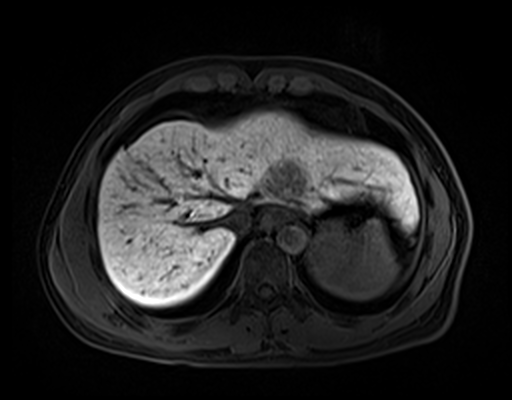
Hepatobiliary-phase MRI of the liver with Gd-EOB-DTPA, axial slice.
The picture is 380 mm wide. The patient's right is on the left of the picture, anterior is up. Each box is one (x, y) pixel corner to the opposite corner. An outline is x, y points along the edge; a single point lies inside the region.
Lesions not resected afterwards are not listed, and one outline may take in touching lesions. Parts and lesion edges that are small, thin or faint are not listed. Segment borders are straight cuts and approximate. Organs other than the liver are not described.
Couinaud segment II lies at outline 266,112 287,114 316,134 365,142 391,152 413,190 417,210 413,225 402,223 388,192 375,185 345,199 326,199 323,207 311,211 299,203 264,201 259,191 248,195 228,126. Couinaud segment IV: outline 180,120 199,124 208,130 229,130 239,158 247,194 245,197 222,201 198,193 130,149 130,146 148,130 164,122. Couinaud segment VII lies at outline 184,228 197,228 202,232 223,228 233,234 233,243 219,265 207,277 190,287 187,295 169,303 150,305 128,297 112,281 104,263 102,250 167,238. Couinaud segment VIII lies at outline 128,148 198,194 225,202 229,209 223,215 207,221 186,223 183,229 167,237 102,249 98,235 100,186 114,156 120,150. The focal liver lesion lies at outline 276,160 291,160 305,174 303,191 285,201 272,199 262,191 262,174, located in Couinaud segment II, longest diameter 34 mm here, darker than the surrounding parenchyma.